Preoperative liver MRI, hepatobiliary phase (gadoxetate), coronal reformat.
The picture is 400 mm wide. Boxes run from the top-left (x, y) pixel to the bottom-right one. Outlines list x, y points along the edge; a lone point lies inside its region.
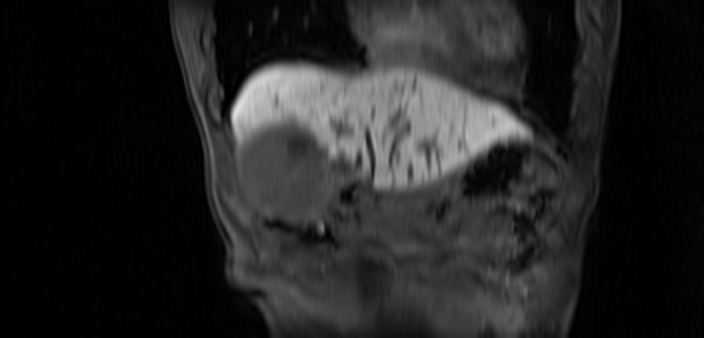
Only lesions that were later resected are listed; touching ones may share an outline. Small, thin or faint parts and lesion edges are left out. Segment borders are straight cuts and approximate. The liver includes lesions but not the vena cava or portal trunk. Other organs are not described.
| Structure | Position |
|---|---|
| liver | outline 277,63 312,63 331,74 426,69 504,106 531,135 492,142 469,157 466,168 441,173 428,184 375,189 376,159 367,131 371,194 335,194 331,209 320,216 310,216 302,226 281,226 242,188 232,120 244,85 |
| lesion | outline 277,121 304,121 315,133 319,148 360,158 363,165 352,184 329,184 323,204 317,205 306,221 273,216 268,205 256,204 260,196 250,194 240,183 242,143 255,132 274,127; in S4, partly also S5; longest diameter 72 mm here; hypointense relative to the liver |